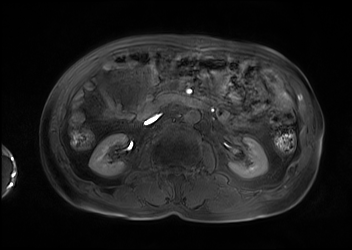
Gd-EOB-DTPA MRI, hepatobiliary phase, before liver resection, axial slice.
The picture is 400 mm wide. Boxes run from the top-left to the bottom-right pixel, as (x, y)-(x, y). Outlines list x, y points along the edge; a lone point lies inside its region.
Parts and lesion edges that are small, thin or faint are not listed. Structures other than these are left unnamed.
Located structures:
- Right paraspinal muscle group (erector spinae): (155, 192)
- Left paraspinal muscle group (erector spinae): (216, 198)